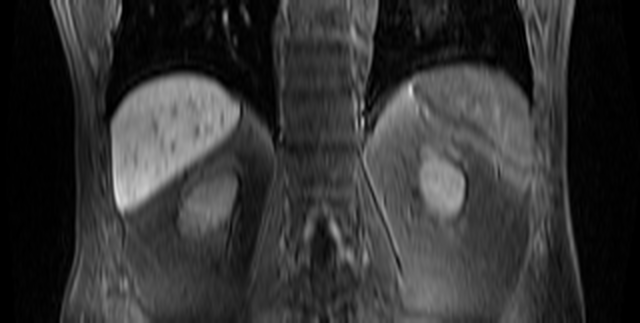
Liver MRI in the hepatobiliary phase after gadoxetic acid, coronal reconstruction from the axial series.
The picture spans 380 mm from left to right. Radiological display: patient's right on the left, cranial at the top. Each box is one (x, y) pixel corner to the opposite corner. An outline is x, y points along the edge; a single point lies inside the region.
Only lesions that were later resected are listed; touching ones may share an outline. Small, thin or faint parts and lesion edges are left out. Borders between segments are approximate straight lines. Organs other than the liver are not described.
Segment 6 occupies (112, 101) to (239, 211). Segment 7: (128, 76) to (229, 100).
No lesion that was later resected is cut by this slice.